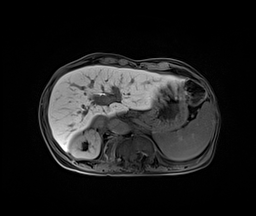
Gd-EOB-DTPA MRI, hepatobiliary phase, before liver resection, transverse slice.
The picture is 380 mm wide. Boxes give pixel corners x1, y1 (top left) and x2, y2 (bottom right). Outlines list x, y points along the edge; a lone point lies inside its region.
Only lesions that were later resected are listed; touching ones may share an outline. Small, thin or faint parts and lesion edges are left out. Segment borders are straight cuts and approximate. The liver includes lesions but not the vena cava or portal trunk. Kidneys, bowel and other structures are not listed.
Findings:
- Liver: outline 95,65 142,70 160,75 169,75 178,79 178,81 168,82 160,87 147,108 128,107 125,111 117,112 109,116 100,113 94,115 87,126 72,136 68,142 67,149 65,150 55,139 49,123 48,112 53,88 58,80 65,74 77,69
- Spleen: outline 205,102 209,103 211,106 211,131 205,147 200,153 189,158 177,159 166,156 157,142 158,137 165,133 173,133 174,131 178,131 185,127 197,117 198,111
No resected lesion lies on this slice.